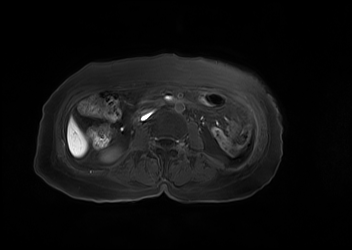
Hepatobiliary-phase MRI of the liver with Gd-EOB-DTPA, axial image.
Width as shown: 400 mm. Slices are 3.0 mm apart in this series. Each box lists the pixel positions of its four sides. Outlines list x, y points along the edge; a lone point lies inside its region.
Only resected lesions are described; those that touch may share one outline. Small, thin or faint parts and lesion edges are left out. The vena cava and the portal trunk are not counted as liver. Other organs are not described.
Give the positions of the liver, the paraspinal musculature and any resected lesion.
Liver: left=67, top=116, right=87, bottom=156. The right paraspinal musculature is seen at (128, 171). The left paraspinal musculature occupies left=168, top=159, right=214, bottom=185.
This slice passes through no resected lesion.